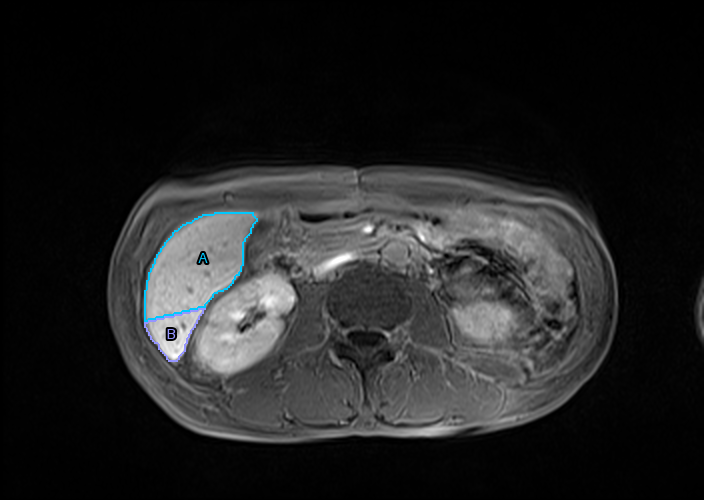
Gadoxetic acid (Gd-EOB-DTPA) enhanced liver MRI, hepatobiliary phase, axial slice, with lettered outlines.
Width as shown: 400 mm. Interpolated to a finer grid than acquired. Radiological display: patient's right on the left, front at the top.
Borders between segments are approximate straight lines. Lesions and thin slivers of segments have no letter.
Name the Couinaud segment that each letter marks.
A: segment V
B: segment VI